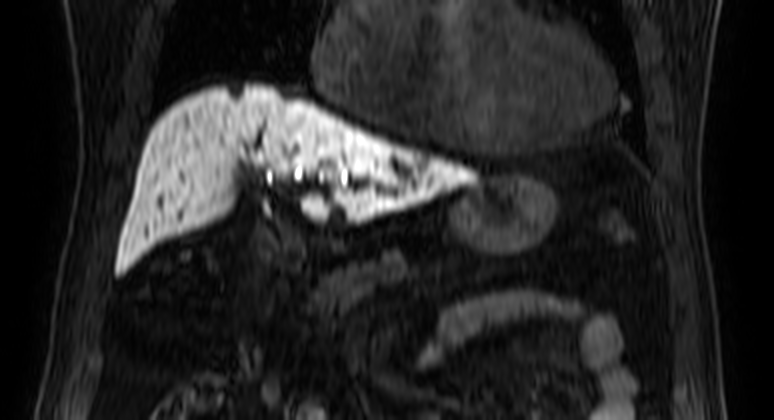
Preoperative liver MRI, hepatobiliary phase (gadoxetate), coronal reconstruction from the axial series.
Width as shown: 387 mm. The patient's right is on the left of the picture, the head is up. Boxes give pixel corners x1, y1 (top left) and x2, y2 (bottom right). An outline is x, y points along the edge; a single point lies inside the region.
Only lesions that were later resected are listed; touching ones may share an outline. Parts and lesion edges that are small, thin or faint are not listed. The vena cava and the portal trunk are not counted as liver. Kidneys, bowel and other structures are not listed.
Anatomy and findings:
- Liver: outline 225,80 268,80 291,96 334,108 351,124 418,144 429,156 454,160 473,173 469,178 475,182 453,183 450,191 435,191 420,203 373,211 364,219 313,219 302,205 313,192 328,186 314,171 237,171 241,190 230,215 145,247 137,266 117,275 152,125 179,100
- Hepatic lesion: outline 395,148 418,148 418,151 411,151 409,154 426,156 432,160 433,166 437,169 433,173 433,178 445,181 443,190 379,191 378,185 383,180 388,180 392,174 382,169 388,166; longest diameter 34 mm here